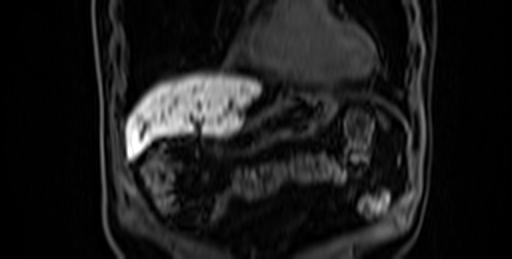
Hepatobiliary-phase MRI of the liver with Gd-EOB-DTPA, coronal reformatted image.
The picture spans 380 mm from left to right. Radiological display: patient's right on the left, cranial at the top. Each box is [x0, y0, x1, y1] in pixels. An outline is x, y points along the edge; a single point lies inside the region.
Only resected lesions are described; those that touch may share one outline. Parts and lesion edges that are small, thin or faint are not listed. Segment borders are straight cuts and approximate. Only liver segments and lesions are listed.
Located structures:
- Segment II (left lateral section, superior): [216, 77, 261, 105]
- Segment III (left lateral section, inferior): [202, 105, 245, 137]
- Segment IV (left medial section): [126, 73, 219, 157]